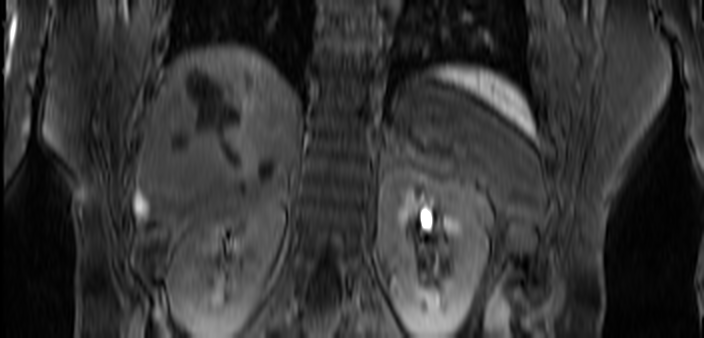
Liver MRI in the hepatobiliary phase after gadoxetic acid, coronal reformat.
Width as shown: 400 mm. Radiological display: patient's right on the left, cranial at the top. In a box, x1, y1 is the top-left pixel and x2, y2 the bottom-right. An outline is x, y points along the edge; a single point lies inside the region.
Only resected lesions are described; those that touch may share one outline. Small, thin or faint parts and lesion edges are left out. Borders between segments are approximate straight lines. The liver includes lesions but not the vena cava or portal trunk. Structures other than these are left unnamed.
Liver: box x1=134 y1=53 x2=301 y2=226 and outline 441,69 486,69 489,74 498,74 525,101 533,117 531,130 523,131 516,120 508,120 490,99 485,99 474,89 465,89 462,83 454,83 452,78 439,78. Spleen: outline 410,85 458,90 520,132 537,159 547,209 523,210 512,204 506,189 493,189 496,175 478,162 480,154 467,142 419,136 428,117 400,109 408,98 400,91. The hepatic lesion is seen at x1=136 y1=53 x2=299 y2=226, lying in S6 and S7, longest diameter 114 mm here, hypointense to the surrounding liver.